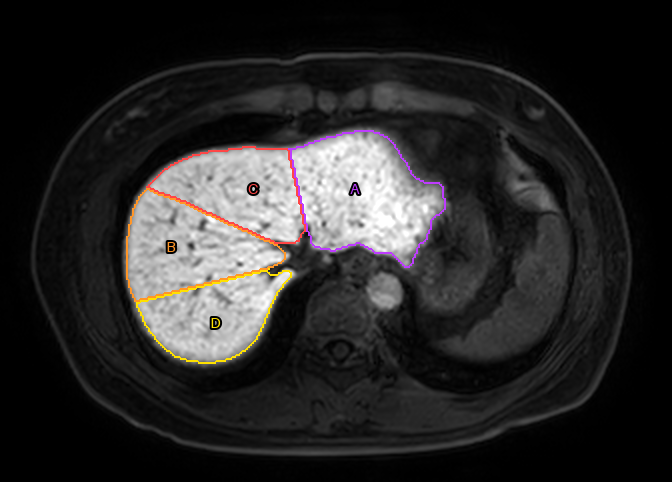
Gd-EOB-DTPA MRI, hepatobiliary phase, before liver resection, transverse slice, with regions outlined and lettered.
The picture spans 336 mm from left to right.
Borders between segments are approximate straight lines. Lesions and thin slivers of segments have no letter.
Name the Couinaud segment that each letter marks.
A: segment II (left lateral section, superior)
B: segment VIII (right anterior section, superior)
C: segment IV (left medial section)
D: segment VII (right posterior section, superior)